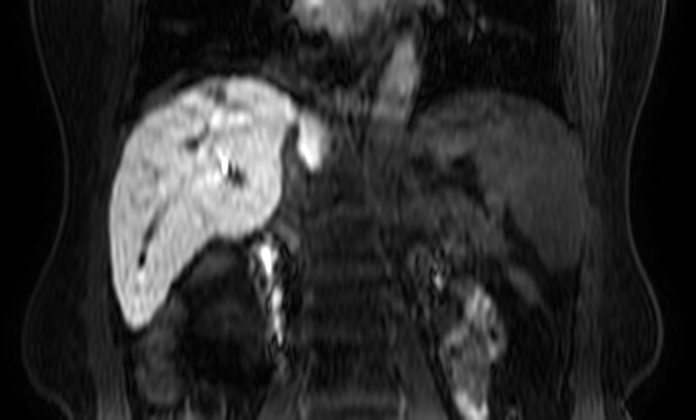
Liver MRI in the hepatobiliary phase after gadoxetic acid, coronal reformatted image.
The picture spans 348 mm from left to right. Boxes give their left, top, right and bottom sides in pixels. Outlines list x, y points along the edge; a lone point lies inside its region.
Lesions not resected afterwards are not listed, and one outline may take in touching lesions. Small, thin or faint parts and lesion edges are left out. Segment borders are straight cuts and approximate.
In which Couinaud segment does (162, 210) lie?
Segment VI.
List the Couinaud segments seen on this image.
Segments I, VI and VII.
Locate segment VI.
Outline (124, 160) (279, 160) (281, 169) (277, 202) (269, 214) (248, 231) (211, 235) (197, 247) (169, 281) (161, 302) (140, 327) (133, 327) (122, 310) (112, 266) (110, 205).
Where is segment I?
Outline (297, 120) (323, 121) (325, 130) (321, 138) (327, 146) (319, 149) (325, 154) (317, 161) (321, 165) (318, 171) (311, 171) (302, 162) (298, 154) (298, 145) (296, 141) (300, 138) (300, 129) (296, 122).
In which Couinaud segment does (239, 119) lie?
Segment VII.